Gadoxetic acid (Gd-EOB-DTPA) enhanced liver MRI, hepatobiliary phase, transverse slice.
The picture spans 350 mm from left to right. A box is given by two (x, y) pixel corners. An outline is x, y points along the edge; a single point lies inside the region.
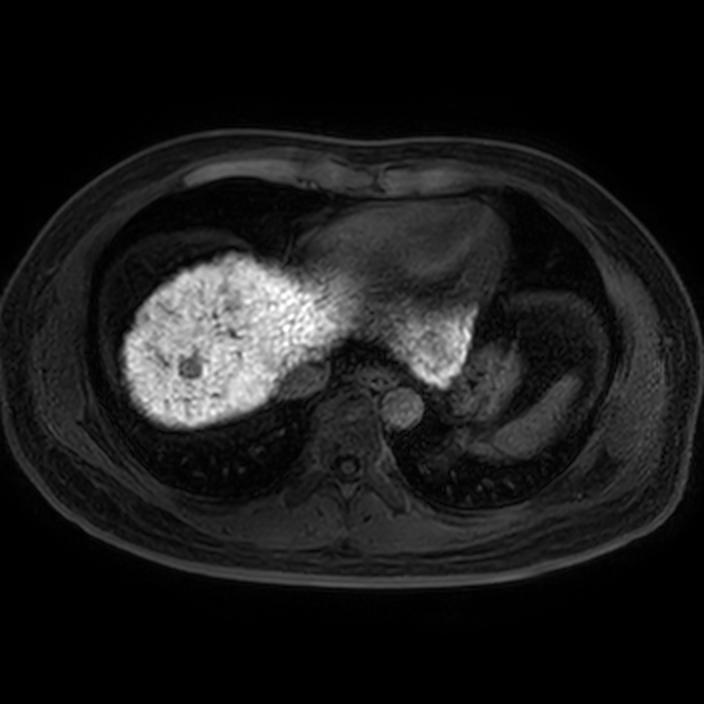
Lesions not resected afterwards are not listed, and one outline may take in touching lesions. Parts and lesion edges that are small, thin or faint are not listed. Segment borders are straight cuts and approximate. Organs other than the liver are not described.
On this slice:
- S2: outline (268, 272) (294, 282) (345, 282) (349, 297) (355, 302) (347, 327) (329, 343) (308, 349) (298, 357) and outline (472, 306) (475, 331) (463, 367) (449, 383) (436, 385) (426, 381) (392, 343) (390, 328) (394, 324) (427, 320)
- S4: outline (226, 260) (253, 264) (267, 272) (297, 356) (277, 375) (146, 311) (156, 296) (182, 274)
- S7: (251, 403)
- S8: outline (142, 312) (273, 374) (271, 389) (265, 395) (179, 423) (166, 423) (154, 417) (134, 397) (126, 375) (126, 340)